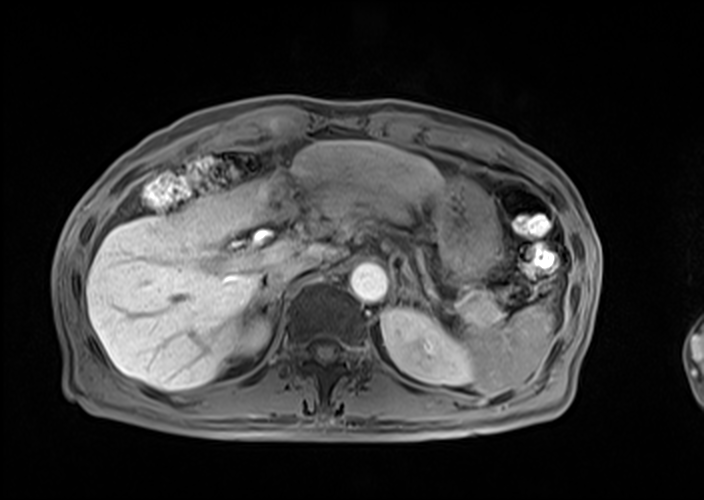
Gadoxetic acid (Gd-EOB-DTPA) enhanced liver MRI, hepatobiliary phase, axial image.
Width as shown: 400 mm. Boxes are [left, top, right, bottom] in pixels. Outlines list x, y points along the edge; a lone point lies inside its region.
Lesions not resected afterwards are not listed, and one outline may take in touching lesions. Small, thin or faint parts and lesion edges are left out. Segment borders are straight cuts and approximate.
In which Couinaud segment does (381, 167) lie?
Segment III (left lateral section, inferior).
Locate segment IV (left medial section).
Outline 268,180 273,180 273,187 267,196 267,205 251,225 237,233 178,213 180,208 200,198.
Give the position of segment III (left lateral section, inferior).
Outline 322,140 389,142 412,156 429,160 443,178 443,185 411,201 345,181 304,185 304,180 294,175 292,162 302,148.
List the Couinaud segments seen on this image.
Segments III, IV, VII and VIII.
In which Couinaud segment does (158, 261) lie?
Segment VIII (right anterior section, superior).